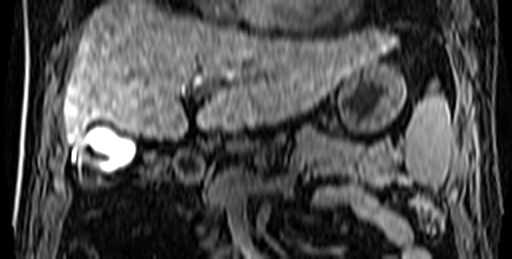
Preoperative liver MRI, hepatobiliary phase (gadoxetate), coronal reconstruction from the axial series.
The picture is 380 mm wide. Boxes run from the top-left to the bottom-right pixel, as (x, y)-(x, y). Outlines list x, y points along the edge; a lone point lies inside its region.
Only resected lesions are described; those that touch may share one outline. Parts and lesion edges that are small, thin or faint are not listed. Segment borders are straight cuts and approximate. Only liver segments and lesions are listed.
Segment 2 is seen at (248, 64). Segment 3: (231, 110). Segment 4 is seen at (158, 55). Segment 5: (78, 111). Segment 8 lies at (93, 70).
No resected lesion lies on this slice.